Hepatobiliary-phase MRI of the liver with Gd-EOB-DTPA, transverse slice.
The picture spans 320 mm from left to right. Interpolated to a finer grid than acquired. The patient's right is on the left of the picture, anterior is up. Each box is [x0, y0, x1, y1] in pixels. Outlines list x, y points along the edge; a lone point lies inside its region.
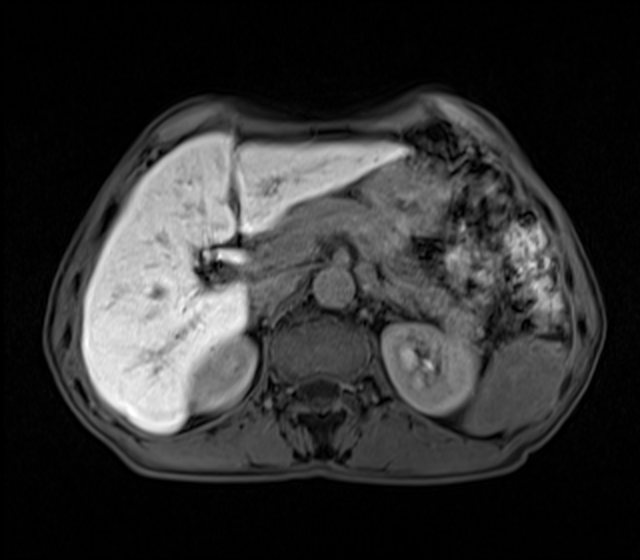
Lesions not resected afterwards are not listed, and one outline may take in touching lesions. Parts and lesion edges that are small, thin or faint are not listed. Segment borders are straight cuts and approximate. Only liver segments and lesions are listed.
Segment III: [232, 140, 413, 237]. Segment IV occupies outline 208,134 223,134 231,140 233,167 227,205 235,229 221,241 140,185 164,156 184,142. Segment V is seen at outline 138,186 159,196 213,238 193,252 193,273 204,284 245,282 247,289 86,299 102,250. Segment VI occupies [82, 292, 247, 433].
No lesion that was later resected is cut by this slice.